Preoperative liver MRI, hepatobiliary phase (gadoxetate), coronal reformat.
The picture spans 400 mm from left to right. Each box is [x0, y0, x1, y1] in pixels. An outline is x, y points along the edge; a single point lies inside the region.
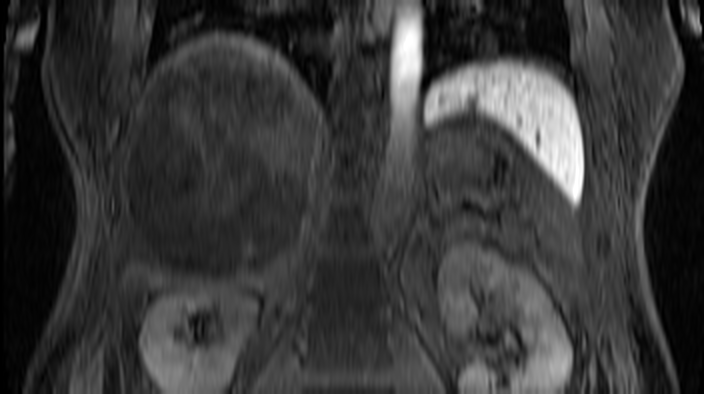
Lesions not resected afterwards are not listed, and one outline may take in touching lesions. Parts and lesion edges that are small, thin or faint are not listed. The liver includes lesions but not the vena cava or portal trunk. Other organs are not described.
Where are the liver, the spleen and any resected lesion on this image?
The liver lies at outline 201,31 254,31 261,43 279,50 309,87 323,118 311,220 297,250 285,253 282,276 268,282 155,288 160,272 134,263 132,229 120,226 126,207 120,183 124,149 132,146 128,136 152,69 and outline 521,55 530,55 543,68 552,68 565,90 573,93 585,161 578,208 534,164 524,143 514,140 512,130 503,128 484,110 457,110 454,116 441,116 438,122 422,121 426,93 437,80 446,80 459,68 480,68 483,62 518,62. The spleen is seen at outline 515,179 546,179 549,185 555,186 561,201 569,204 577,223 580,264 569,264 566,258 557,258 554,251 546,250 534,192 526,184 515,184. Liver lesion: outline 183,49 272,55 283,74 295,75 319,118 311,201 295,250 268,282 192,276 171,282 132,238 126,167 144,93 152,75, measuring 141 mm on this slice.